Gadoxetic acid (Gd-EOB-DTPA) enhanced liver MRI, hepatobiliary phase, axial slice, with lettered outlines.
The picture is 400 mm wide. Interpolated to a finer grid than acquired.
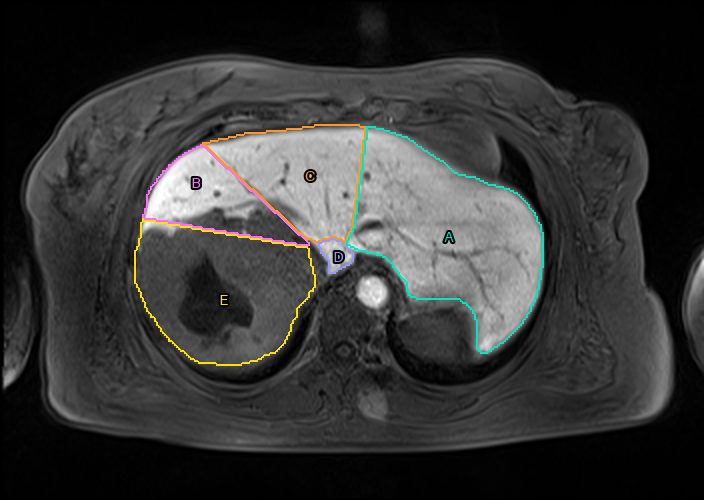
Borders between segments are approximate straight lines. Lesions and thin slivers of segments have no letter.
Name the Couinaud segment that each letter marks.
A: segment II
B: segment VIII
C: segment IV
D: segment I
E: segment VII